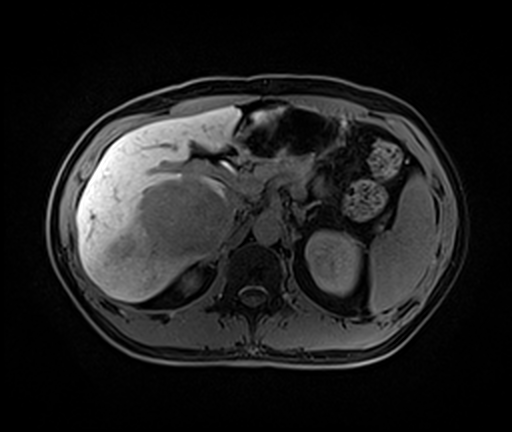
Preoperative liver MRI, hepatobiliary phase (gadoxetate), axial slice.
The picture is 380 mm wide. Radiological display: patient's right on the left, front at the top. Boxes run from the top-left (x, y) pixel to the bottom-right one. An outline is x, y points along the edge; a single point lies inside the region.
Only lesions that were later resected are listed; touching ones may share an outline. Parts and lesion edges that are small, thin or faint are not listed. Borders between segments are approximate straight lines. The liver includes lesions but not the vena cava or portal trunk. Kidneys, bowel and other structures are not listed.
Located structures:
- Liver: (78, 106) to (239, 301)
- Spleen: (368, 176) to (433, 313)
- Right paraspinal musculature: (130, 310) to (245, 347)
- Left paraspinal musculature: (260, 312) to (379, 349)
- Liver lesion: (108, 178) to (227, 261); lying in segment VI with extension into segment V; longest diameter 95 mm here; hypointense relative to the liver